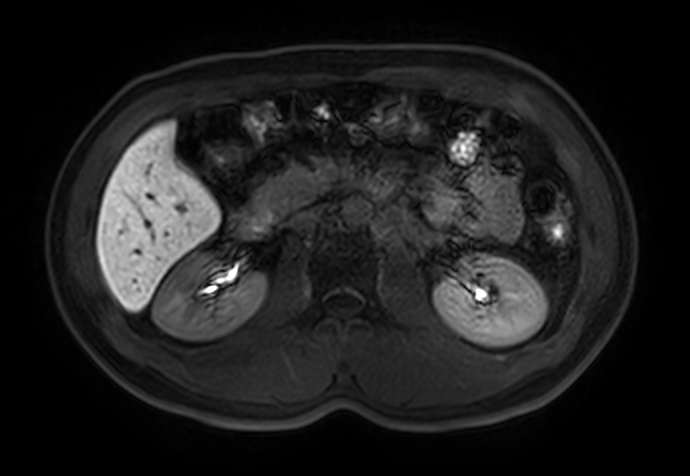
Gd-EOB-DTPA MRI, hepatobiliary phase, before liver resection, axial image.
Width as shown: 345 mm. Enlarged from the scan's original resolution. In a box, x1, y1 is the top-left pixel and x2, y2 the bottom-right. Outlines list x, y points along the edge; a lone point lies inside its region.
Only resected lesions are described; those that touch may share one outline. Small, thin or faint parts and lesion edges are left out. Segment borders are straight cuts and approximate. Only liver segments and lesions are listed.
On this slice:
- Couinaud segment V: x1=98 y1=122 x2=219 y2=237
- Couinaud segment VI: x1=98 y1=232 x2=203 y2=309
No lesion that was later resected is cut by this slice.